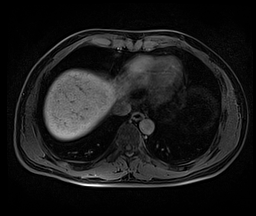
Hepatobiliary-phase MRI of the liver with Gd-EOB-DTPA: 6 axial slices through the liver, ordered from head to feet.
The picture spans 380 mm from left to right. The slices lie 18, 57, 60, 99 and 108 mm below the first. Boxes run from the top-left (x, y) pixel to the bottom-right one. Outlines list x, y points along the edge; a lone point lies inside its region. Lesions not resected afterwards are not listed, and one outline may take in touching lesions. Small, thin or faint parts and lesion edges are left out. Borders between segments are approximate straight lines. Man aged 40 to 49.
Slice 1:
Shows segments II, IV, VII and VIII.
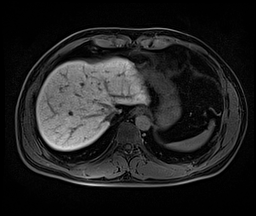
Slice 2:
Shows segments II, IV, VII and VIII.
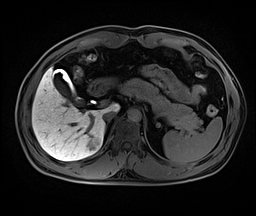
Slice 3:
Shows segments I, V and VI. Liver lesion at (86, 138) to (100, 150), in segment VI, 25 mm across on this slice, darker than the surrounding parenchyma.
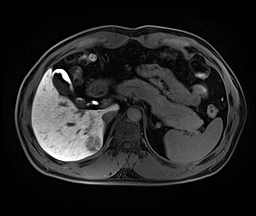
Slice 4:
Shows segments I, V and VI. Liver lesion at (85, 136) to (100, 152), in segment VI, 27 mm across on this slice, darker than the surrounding parenchyma.
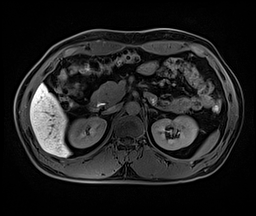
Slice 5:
Shows segments V and VI.
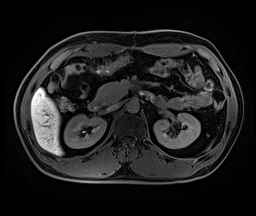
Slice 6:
Shows segments V and VI.
Impression: liver lesion in segment VI, up to 28 mm across; later resected. Histology of the resected specimen: hepatocellular carcinoma. Non-tumoral liver on pathology: fibrosis or cirrhosis.